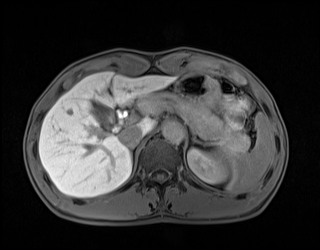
Preoperative liver MRI, hepatobiliary phase (gadoxetate), axial image.
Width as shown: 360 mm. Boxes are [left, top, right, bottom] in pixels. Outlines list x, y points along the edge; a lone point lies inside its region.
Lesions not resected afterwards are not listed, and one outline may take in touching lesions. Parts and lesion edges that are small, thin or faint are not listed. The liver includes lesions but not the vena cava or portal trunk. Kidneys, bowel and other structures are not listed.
On this slice:
- Liver: outline 100,70 111,70 130,77 178,75 179,77 166,88 148,97 154,104 154,110 150,113 141,113 127,104 118,108 91,102 94,118 100,126 117,135 121,143 131,152 131,171 127,179 107,192 79,197 63,192 54,185 38,155 38,137 50,106 80,79 and box [136, 116, 157, 136]
- Spleen: outline 259,112 265,115 269,123 272,135 271,158 264,173 253,186 243,190 228,190 226,187 234,175 233,162 224,157 219,151 224,148 233,153 248,156 257,143 256,115
- Focal liver lesion: [65, 107, 73, 116]; 11 mm across on this slice; darker than the surrounding parenchyma